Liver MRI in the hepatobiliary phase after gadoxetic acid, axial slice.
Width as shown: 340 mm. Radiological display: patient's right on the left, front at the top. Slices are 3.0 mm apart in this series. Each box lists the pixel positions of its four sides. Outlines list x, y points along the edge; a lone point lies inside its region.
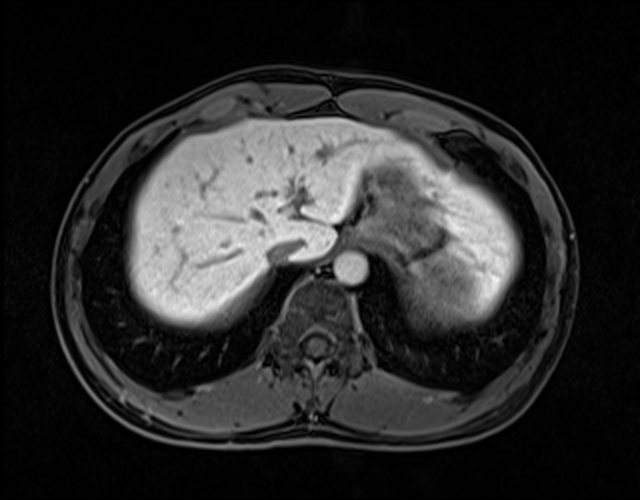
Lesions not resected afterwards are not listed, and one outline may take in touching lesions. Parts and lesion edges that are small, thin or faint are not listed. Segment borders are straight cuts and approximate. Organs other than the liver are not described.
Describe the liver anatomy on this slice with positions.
Segment I (caudate lobe): outline (292, 218) (307, 218) (333, 226) (337, 237) (329, 251) (313, 259) (292, 259) (300, 244) (282, 239) (282, 230). Segment II (left lateral section, superior): outline (312, 118) (345, 118) (387, 130) (499, 210) (515, 263) (487, 311) (474, 307) (474, 266) (456, 251) (454, 234) (434, 217) (432, 202) (405, 167) (364, 169) (345, 215) (333, 225) (302, 217) (300, 120). Segment IV (left medial section) lies at outline (244, 120) (299, 120) (301, 189) (295, 198) (297, 217) (288, 219) (281, 231) (270, 223) (202, 139) (202, 134) (211, 134). Segment VII (right posterior section, superior) is seen at outline (264, 252) (265, 269) (219, 313) (203, 321) (168, 319) (148, 307) (134, 287) (132, 262). Segment VIII (right anterior section, superior) lies at outline (190, 136) (201, 136) (269, 223) (281, 232) (283, 241) (267, 253) (130, 263) (138, 196) (154, 168).
No lesion that was later resected is cut by this slice.